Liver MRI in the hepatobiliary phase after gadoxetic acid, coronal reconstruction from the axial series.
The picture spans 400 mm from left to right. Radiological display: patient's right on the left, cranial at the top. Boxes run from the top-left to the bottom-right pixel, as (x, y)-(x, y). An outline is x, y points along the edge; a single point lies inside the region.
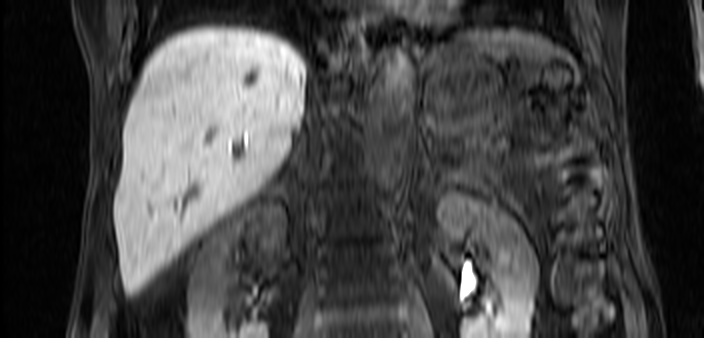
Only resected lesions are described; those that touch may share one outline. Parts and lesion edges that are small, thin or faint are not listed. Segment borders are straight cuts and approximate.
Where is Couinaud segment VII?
Outline (185, 26) (262, 26) (295, 48) (307, 70) (303, 75) (305, 109) (297, 130) (124, 131) (144, 59) (152, 58) (154, 48) (160, 48) (167, 37) (176, 37).
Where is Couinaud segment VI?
Outline (123, 132) (295, 132) (295, 135) (289, 157) (257, 194) (241, 200) (226, 216) (216, 216) (179, 249) (176, 258) (171, 258) (158, 274) (147, 279) (136, 295) (127, 295) (120, 273) (114, 225) (114, 196) (124, 162).
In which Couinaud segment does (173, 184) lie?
Couinaud segment VI.
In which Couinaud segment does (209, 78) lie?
Couinaud segment VII.
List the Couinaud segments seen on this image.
Couinaud segments VI and VII.